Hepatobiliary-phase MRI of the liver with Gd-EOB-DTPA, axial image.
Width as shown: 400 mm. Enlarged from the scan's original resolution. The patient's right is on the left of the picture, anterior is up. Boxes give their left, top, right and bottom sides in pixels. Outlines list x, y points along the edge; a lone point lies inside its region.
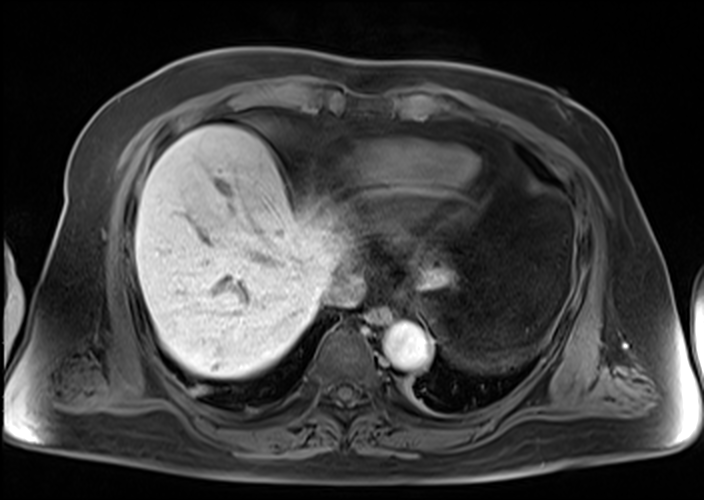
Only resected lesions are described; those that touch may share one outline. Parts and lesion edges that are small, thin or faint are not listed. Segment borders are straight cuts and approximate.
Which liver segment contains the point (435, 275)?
Couinaud segment II.
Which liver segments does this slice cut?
Couinaud segments II, IV, VII and VIII.
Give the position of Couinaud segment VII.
Outline (308, 298) (319, 298) (319, 303) (313, 321) (299, 339) (275, 361) (245, 377) (206, 377) (186, 367) (160, 343) (156, 329) (158, 324).
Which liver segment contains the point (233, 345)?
Couinaud segment VII.